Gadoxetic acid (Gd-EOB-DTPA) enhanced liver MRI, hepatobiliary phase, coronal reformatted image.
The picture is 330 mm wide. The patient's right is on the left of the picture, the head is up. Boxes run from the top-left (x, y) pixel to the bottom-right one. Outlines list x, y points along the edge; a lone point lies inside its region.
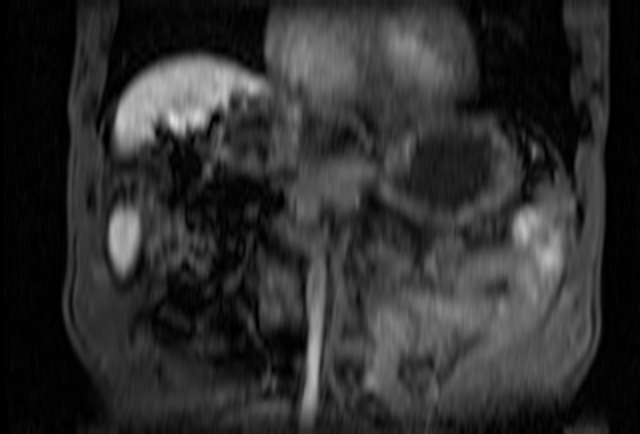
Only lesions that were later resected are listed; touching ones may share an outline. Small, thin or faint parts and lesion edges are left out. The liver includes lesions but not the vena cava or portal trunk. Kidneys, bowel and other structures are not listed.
Liver: (108, 210) to (143, 277) and (110, 54) to (273, 155).
No resected lesion lies on this slice.